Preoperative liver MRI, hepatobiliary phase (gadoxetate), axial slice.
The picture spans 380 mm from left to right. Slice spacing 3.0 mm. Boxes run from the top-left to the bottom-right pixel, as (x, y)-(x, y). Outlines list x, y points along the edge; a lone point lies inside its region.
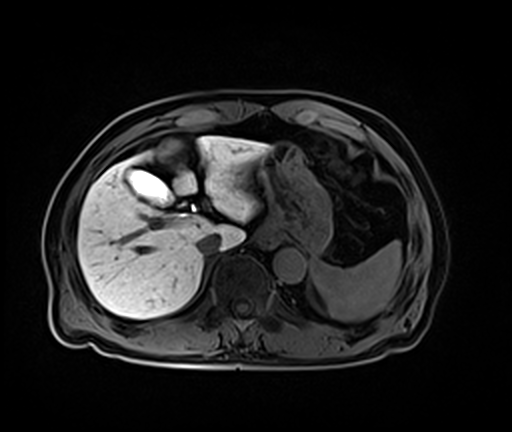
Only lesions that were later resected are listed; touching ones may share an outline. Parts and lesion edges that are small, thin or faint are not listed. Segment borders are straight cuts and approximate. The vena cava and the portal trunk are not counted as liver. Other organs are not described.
{"liver": "outline (166, 138) (177, 138) (181, 147) (165, 159) (154, 153) (128, 165) (121, 174) (125, 187) (142, 204) (164, 216) (235, 224) (245, 237) (229, 249) (220, 247) (220, 236) (215, 233) (204, 235) (195, 244) (203, 260) (201, 275) (197, 289) (181, 307) (143, 319) (118, 315) (96, 299) (80, 265) (82, 206) (102, 174) (138, 154) (157, 152) and outline (182, 170) (187, 170) (195, 176) (197, 189) (193, 193) (180, 195) (174, 189) (174, 180) (178, 177) (178, 174) and outline (202, 136) (243, 138) (267, 146) (267, 149) (259, 157) (252, 159) (241, 172) (241, 189) (253, 202) (253, 211) (247, 219) (236, 221) (214, 205) (214, 200) (206, 189) (208, 166) (198, 143)", "spleen": "outline (392, 240) (401, 244) (399, 271) (383, 307) (377, 313) (355, 319) (334, 319) (310, 279) (308, 262) (317, 258) (338, 272) (353, 272)", "liver lesion": "outline (166, 138) (177, 138) (181, 142) (181, 147) (173, 155) (170, 155) (165, 159) (160, 159) (156, 155) (156, 152) (158, 151) (158, 146); in S4; measuring 21 mm on this slice"}